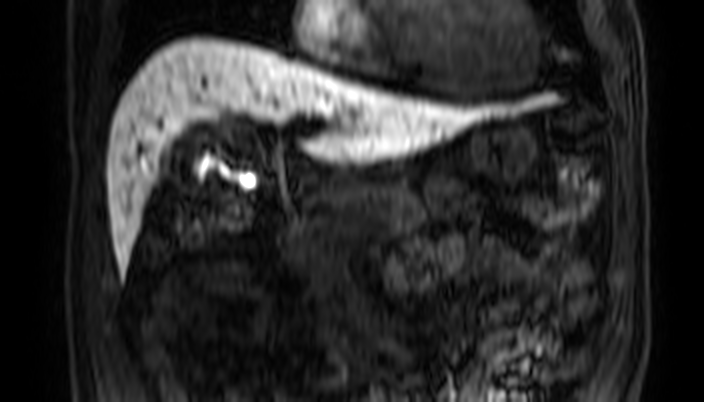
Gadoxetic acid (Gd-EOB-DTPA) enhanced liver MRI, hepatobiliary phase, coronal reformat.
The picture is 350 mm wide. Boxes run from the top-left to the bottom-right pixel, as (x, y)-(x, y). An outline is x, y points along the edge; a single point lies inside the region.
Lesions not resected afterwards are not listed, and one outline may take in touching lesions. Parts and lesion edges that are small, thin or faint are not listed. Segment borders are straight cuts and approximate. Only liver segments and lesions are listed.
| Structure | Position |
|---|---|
| Couinaud segment II | (342, 104) |
| Couinaud segment III | (343, 144) |
| Couinaud segment IV | (258, 83) |
| Couinaud segment V | (132, 159) |
| Couinaud segment VIII | (181, 83) |
This slice passes through no resected lesion.